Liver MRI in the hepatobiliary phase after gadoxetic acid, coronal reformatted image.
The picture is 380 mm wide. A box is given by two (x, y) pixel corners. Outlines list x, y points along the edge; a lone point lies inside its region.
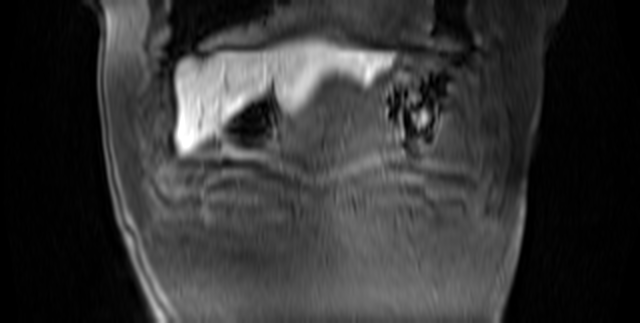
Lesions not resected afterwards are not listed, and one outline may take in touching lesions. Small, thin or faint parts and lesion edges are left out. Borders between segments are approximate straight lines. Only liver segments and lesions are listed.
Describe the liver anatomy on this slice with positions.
Segment 2 is seen at (266, 41)-(391, 66). Segment 3 occupies box (266, 67)-(333, 107) and outline (338, 67) (381, 67) (381, 70) (375, 71) (365, 81) (362, 76) (351, 76) (348, 71) (339, 71). Segment 4: (176, 51)-(277, 143).
No resected lesion lies on this slice.